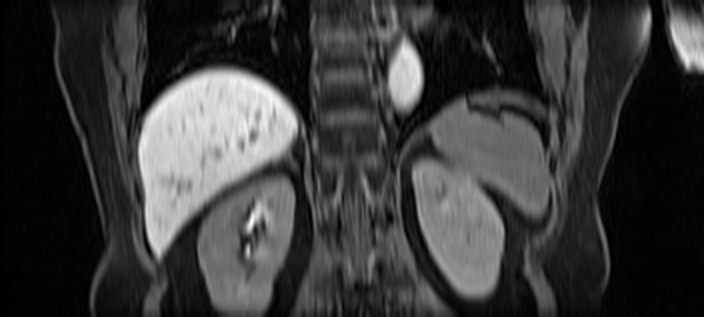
Gadoxetic acid (Gd-EOB-DTPA) enhanced liver MRI, hepatobiliary phase, coronal reformat.
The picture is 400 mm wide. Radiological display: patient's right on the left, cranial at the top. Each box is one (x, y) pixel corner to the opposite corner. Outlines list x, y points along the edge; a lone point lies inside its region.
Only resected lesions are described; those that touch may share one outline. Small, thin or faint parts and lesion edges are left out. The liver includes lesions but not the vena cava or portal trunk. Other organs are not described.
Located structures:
- Liver: (140, 69) to (295, 257)
- Spleen: (430, 100) to (547, 216)
This slice passes through no resected lesion.